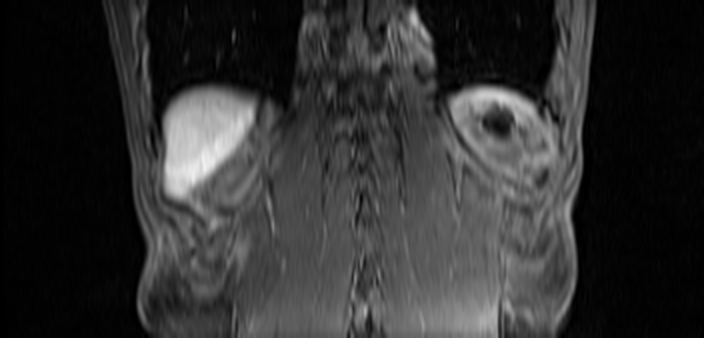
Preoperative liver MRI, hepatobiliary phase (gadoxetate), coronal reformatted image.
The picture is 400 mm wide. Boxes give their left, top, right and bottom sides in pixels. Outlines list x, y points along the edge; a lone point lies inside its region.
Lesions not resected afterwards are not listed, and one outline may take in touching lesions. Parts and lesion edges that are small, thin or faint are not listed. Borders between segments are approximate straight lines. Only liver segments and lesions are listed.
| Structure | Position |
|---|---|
| segment VI | outline (165, 132) (247, 132) (247, 135) (241, 138) (229, 157) (222, 163) (215, 163) (211, 172) (203, 175) (200, 184) (187, 189) (183, 199) (177, 200) (174, 194) (166, 194) (164, 188) (164, 143) (168, 141) |
| segment VII | outline (192, 85) (233, 85) (245, 95) (254, 95) (257, 114) (253, 125) (247, 131) (166, 131) (162, 125) (162, 117) (168, 114) (164, 109) (166, 101) (175, 90) (190, 90) |